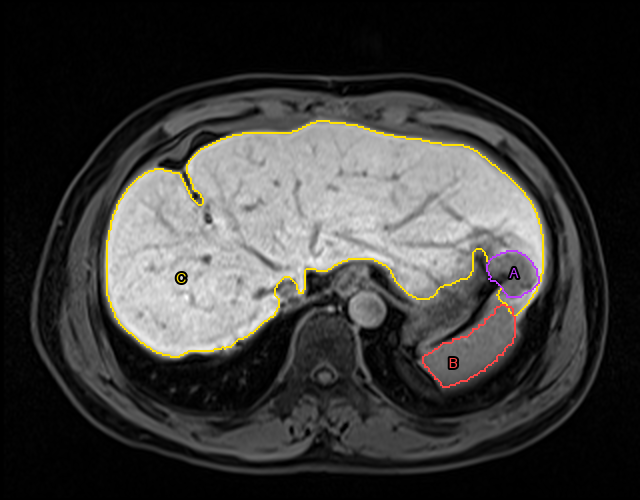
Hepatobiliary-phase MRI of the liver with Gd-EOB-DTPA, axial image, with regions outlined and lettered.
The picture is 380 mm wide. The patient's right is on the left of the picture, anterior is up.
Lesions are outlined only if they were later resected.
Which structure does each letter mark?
A: lesion (later resected)
B: spleen
C: liver